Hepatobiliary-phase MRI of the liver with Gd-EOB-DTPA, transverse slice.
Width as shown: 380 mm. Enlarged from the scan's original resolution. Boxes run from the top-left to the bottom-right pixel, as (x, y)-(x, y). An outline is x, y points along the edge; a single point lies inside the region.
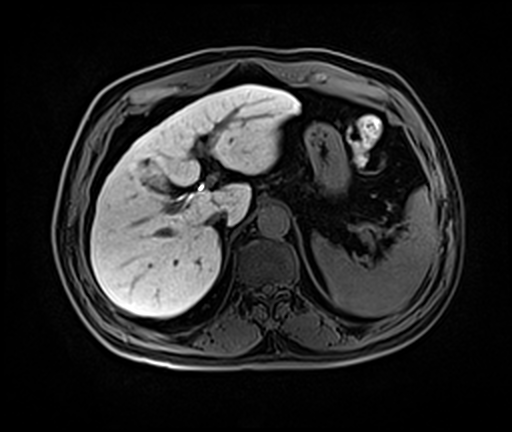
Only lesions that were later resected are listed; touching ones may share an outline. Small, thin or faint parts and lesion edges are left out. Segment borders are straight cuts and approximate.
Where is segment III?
(180, 86)-(301, 173).
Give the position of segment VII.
Outline (202, 226) (209, 226) (219, 234) (221, 273) (211, 282) (209, 291) (195, 307) (167, 319) (158, 319) (151, 315) (140, 317) (118, 309) (98, 287) (90, 252) (99, 252).
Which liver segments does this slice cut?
Segments I, III, IV, VII and VIII.
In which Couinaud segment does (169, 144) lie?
Segment IV.